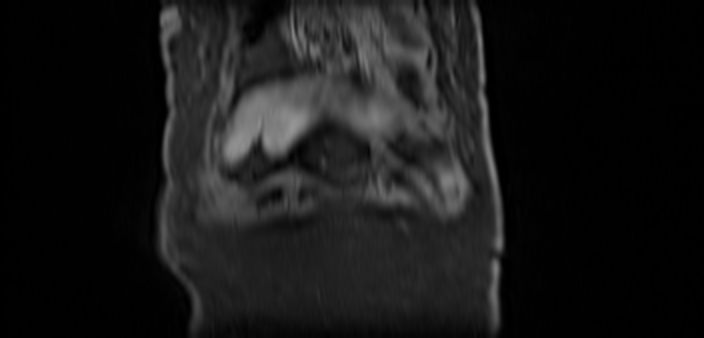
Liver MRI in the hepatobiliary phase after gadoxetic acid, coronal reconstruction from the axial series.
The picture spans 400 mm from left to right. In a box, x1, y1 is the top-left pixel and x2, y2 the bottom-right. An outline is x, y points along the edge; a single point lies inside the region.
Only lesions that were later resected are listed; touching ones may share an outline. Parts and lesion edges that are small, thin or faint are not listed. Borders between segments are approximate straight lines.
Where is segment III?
Outline 283,105 302,106 307,112 305,125 293,133 293,141 288,142 282,152 268,157 268,149 260,141 260,128 and point (371, 122).
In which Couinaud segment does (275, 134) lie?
Segment III.
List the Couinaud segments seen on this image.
Segments III and IV.